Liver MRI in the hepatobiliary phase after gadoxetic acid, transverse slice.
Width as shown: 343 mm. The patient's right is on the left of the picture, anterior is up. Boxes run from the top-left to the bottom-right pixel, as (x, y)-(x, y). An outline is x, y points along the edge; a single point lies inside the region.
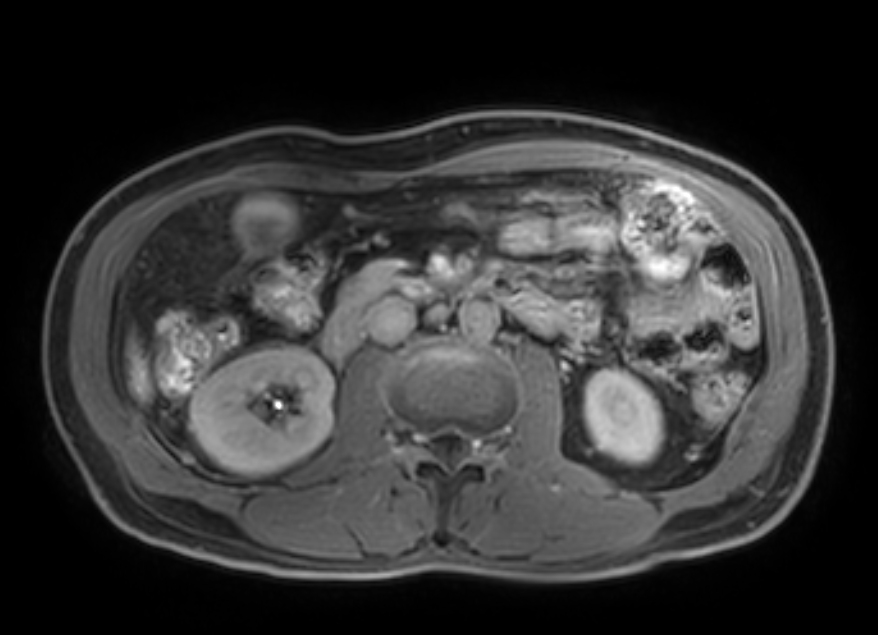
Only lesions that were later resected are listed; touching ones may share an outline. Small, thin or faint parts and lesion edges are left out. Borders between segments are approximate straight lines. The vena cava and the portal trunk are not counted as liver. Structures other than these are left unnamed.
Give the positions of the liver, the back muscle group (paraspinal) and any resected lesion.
Liver: (123, 321)-(153, 406). Right back muscle group (paraspinal): (246, 462)-(437, 556). The left back muscle group (paraspinal) lies at (458, 463)-(654, 556).
This slice passes through no resected lesion.